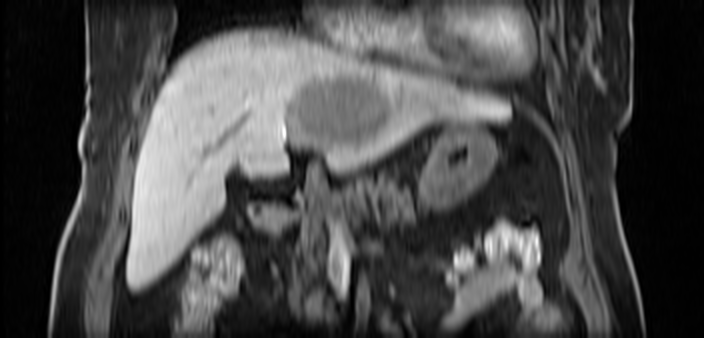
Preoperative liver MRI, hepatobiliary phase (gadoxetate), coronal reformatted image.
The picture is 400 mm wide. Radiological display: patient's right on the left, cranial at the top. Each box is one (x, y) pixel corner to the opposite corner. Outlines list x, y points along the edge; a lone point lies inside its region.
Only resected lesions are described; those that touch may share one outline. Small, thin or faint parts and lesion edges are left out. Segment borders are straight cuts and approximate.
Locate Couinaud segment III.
(328, 153) to (387, 173).
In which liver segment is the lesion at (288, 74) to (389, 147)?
Couinaud segment II with extension into Couinaud segment IV.
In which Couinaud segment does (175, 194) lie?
Couinaud segment V.
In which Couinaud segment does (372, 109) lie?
Couinaud segment II.
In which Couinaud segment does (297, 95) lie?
Couinaud segment IV.
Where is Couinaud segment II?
Outline 330,53 429,79 452,79 461,90 484,90 506,100 511,109 507,120 454,120 452,115 425,120 388,153 327,153 315,142 303,142 302,132 330,114.
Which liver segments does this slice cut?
Couinaud segments II, III, IV, V and VIII.